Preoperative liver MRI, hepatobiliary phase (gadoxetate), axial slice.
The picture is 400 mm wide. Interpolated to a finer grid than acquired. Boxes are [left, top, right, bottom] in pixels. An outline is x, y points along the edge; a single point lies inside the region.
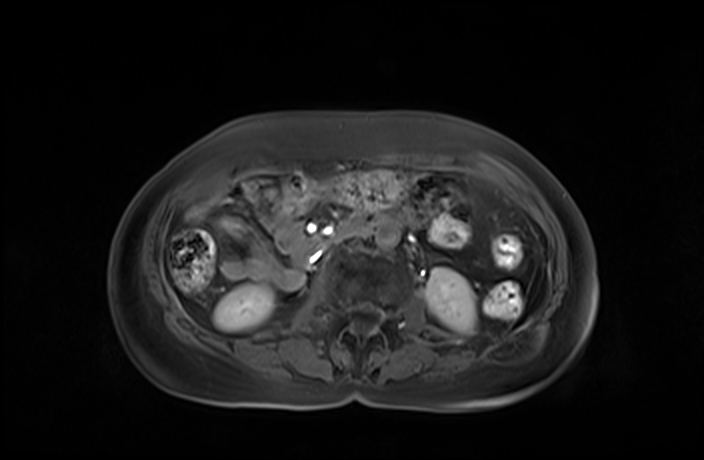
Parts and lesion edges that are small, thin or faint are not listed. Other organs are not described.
Findings:
- Right back muscle group (paraspinal): outline 288,338 307,338 312,344 321,340 321,357 330,362 330,348 341,344 347,367 332,361 328,381 284,361 287,375 282,377 248,363 236,351 238,340 271,344
- Left back muscle group (paraspinal): outline 412,340 425,342 440,356 450,352 471,352 473,355 465,367 451,373 424,375 424,370 420,369 397,379 390,377 380,385 380,368 368,365 370,356 378,350 395,352